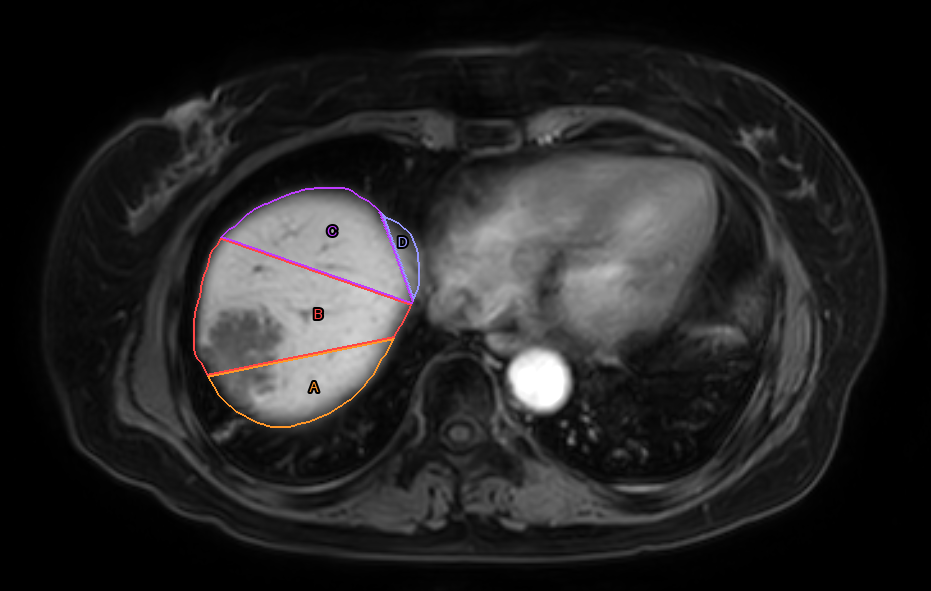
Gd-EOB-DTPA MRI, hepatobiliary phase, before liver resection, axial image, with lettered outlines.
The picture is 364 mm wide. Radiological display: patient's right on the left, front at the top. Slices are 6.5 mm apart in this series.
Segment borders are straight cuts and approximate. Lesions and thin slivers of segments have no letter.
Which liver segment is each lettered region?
A: segment 7
B: segment 8
C: segment 4
D: segment 2